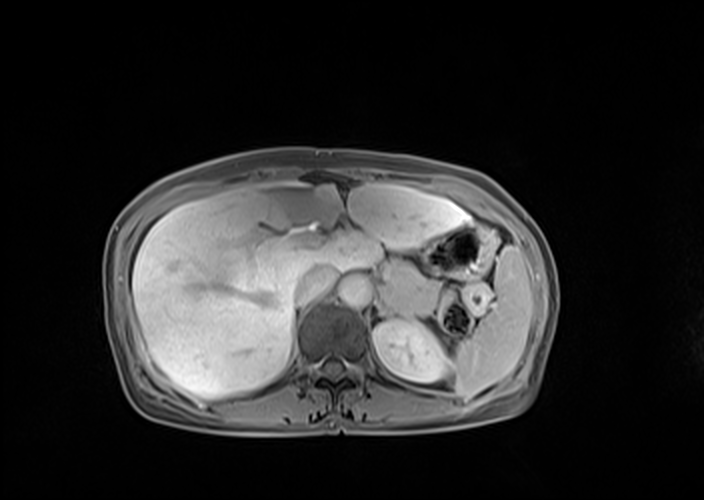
Gadoxetic acid (Gd-EOB-DTPA) enhanced liver MRI, hepatobiliary phase, transverse slice.
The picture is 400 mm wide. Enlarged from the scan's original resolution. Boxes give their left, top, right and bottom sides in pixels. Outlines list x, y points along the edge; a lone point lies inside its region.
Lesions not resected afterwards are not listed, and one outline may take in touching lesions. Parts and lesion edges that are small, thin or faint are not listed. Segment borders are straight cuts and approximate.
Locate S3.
Outline (366, 182) (401, 184) (426, 194) (439, 194) (453, 200) (469, 214) (471, 221) (426, 239) (425, 247) (386, 249) (348, 213) (350, 188).
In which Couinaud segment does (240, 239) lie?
S8.
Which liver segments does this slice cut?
S1, S3, S4, S7 and S8.
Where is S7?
Outline (136, 260) (293, 310) (293, 345) (285, 365) (261, 387) (217, 399) (198, 397) (176, 385) (158, 369) (148, 351) (134, 303).